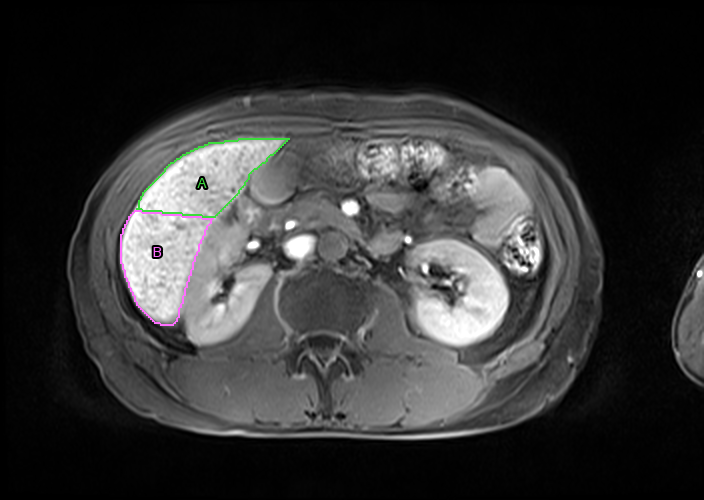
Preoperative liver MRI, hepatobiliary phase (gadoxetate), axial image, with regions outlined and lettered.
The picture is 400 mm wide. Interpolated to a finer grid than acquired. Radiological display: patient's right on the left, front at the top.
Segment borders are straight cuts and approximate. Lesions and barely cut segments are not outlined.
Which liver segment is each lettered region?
A: segment V (right anterior section, inferior)
B: segment VI (right posterior section, inferior)